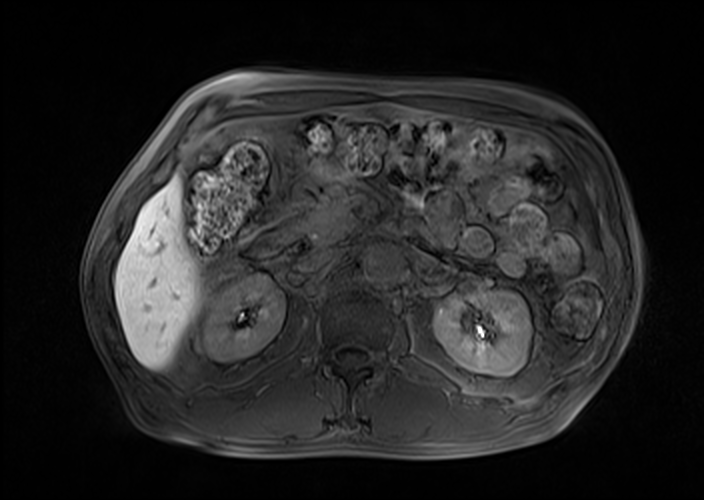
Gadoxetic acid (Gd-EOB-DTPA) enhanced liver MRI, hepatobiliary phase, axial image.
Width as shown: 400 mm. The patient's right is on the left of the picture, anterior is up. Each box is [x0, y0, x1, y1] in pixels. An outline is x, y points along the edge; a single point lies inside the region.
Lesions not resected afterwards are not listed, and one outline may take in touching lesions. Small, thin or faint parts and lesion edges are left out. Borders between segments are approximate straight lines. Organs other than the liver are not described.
{"segment V": "(157, 246)", "segment VI": "(154, 308)"}